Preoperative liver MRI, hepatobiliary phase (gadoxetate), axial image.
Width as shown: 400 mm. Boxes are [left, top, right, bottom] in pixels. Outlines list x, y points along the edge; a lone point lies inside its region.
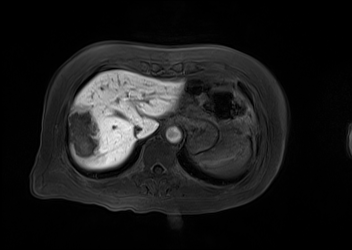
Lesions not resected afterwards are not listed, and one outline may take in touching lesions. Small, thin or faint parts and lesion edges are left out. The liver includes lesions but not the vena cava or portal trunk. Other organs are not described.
The liver is seen at outline 115,70 135,72 162,82 181,82 181,89 173,106 167,111 158,115 140,114 141,119 152,119 158,126 145,137 139,138 137,135 142,128 136,123 133,127 135,140 119,163 104,168 84,168 74,159 69,146 71,108 79,93 93,78. Spleen: outline 245,146 249,147 249,154 247,160 246,160 238,169 235,170 234,172 217,173 211,168 212,166 216,166 220,165 221,163 232,161 237,155 244,152. The lesion lies at outline 86,110 90,111 92,115 91,117 97,124 98,132 95,138 98,141 99,145 91,155 80,157 76,154 72,144 69,117 73,112 83,112, longest diameter 55 mm here, darker than the surrounding parenchyma.